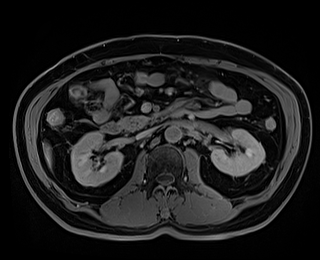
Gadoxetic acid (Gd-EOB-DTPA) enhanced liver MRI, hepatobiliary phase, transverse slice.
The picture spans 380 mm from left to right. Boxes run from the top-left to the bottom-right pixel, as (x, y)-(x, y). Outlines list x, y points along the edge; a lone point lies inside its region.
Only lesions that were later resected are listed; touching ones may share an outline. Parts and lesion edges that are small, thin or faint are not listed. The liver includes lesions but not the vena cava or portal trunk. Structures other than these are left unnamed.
{"liver": "(47, 151)", "right paraspinal musculature": "(101, 191)-(162, 224)", "left paraspinal musculature": "(168, 192)-(231, 224)"}
This slice passes through no resected lesion.